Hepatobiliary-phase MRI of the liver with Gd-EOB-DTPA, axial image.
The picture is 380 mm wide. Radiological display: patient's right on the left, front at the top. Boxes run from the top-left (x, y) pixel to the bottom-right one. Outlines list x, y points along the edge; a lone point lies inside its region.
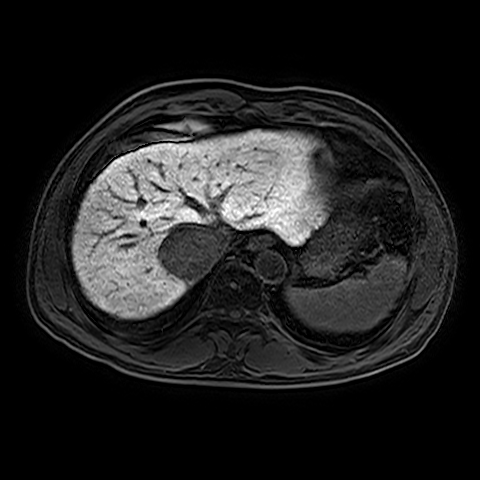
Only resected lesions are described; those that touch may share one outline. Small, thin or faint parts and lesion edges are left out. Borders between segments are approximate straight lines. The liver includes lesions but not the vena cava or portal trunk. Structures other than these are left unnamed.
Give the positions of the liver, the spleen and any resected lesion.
The liver lies at (73, 130) to (325, 317). The spleen lies at (287, 259) to (404, 329). The hepatic lesion occupies (158, 224) to (226, 280), in Couinaud segment VII with extension into Couinaud segment VIII, measuring 57 mm on this slice, hypointense to the surrounding liver.